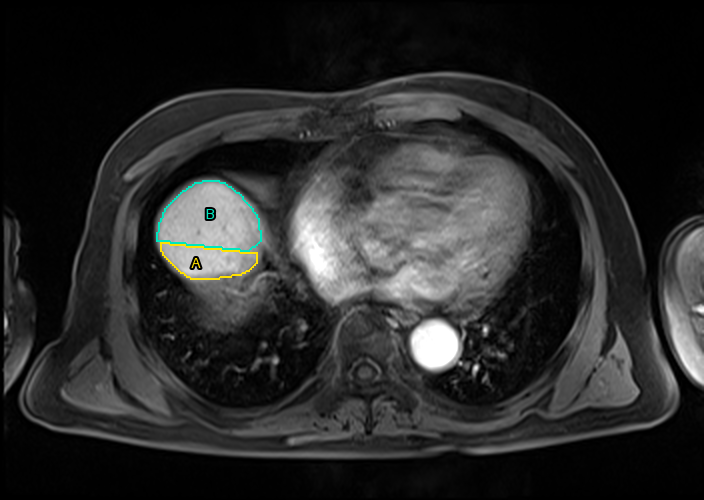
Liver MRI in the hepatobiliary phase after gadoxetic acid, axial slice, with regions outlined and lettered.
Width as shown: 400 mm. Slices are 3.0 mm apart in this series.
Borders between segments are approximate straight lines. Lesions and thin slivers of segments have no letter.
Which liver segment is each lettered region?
A: S8
B: S4